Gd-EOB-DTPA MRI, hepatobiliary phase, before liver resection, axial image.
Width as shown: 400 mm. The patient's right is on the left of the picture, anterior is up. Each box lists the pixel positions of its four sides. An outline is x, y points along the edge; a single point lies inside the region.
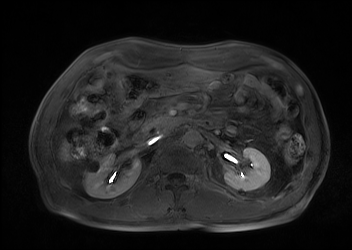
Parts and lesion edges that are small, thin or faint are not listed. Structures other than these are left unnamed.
The right paraspinal muscle group lies at (148, 203). Left paraspinal muscle group: (202, 203).